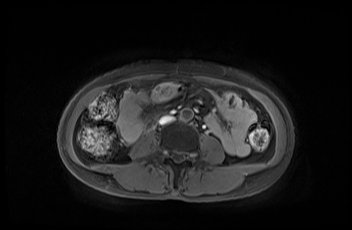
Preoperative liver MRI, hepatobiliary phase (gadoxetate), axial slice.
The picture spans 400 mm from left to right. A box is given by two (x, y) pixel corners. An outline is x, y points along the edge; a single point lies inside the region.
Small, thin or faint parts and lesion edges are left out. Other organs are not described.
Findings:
- Right back muscle group (paraspinal): outline (138, 165) (148, 165) (151, 171) (156, 170) (159, 173) (162, 170) (164, 171) (166, 175) (166, 183) (164, 185) (163, 192) (155, 192) (138, 188) (126, 188) (116, 179) (115, 175) (120, 171)
- Left back muscle group (paraspinal): outline (211, 169) (219, 169) (241, 174) (243, 176) (243, 180) (226, 192) (199, 194) (185, 193) (186, 172) (192, 171) (194, 173) (201, 174) (203, 171) (208, 171)